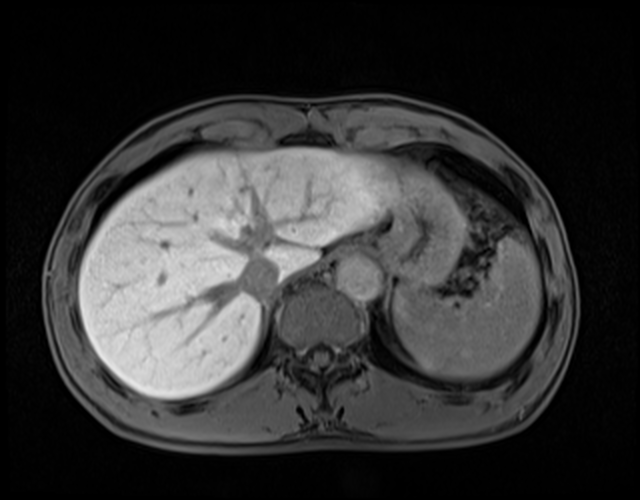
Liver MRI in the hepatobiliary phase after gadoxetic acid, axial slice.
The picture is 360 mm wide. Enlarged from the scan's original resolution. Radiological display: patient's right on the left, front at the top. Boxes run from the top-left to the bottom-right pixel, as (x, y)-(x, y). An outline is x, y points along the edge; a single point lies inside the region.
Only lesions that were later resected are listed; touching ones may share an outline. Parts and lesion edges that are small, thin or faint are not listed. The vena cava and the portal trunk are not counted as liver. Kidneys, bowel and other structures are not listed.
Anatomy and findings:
- Liver: (78, 148)-(395, 399)
- Spleen: outline (506, 238) (527, 246) (539, 268) (539, 307) (535, 325) (523, 347) (489, 373) (452, 375) (432, 371) (412, 355) (394, 325) (396, 288) (403, 286) (407, 299) (424, 312) (445, 314) (463, 310) (488, 289) (500, 244)
No lesion that was later resected is cut by this slice.